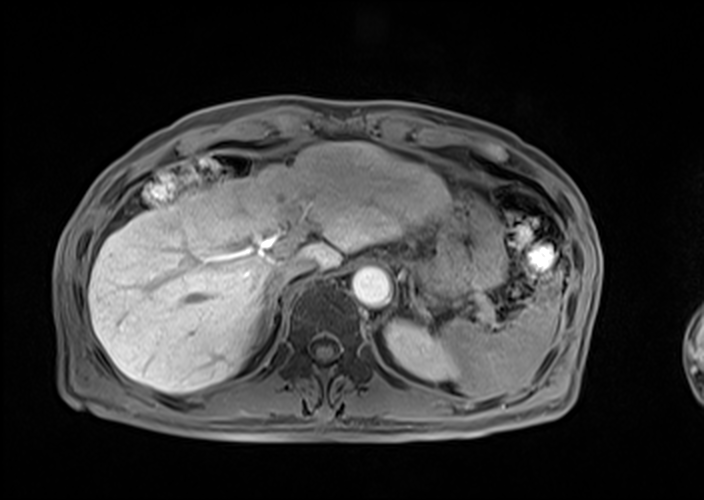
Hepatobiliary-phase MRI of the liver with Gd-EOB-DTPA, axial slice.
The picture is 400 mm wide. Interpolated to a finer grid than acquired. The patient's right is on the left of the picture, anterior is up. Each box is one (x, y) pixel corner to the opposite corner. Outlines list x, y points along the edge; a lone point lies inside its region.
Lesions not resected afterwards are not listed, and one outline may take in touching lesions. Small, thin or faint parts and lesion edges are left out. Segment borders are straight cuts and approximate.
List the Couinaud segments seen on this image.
S1, S2, S4, S7 and S8.
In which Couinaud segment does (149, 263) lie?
S8.
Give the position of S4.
Outline 268,168 295,168 317,227 282,229 259,241 248,241 148,215 184,196 205,192 218,184 247,180.
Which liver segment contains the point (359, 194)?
S2.
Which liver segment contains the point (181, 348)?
S7.